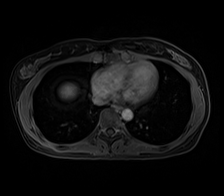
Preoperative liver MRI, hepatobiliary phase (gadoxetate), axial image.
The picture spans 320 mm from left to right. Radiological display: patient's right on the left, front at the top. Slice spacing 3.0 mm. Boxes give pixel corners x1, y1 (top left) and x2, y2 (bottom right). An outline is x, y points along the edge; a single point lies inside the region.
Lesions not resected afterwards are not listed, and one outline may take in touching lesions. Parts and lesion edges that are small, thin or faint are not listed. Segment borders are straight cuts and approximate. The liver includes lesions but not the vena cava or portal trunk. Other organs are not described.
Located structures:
- Liver: x1=61 y1=85 x2=74 y2=96